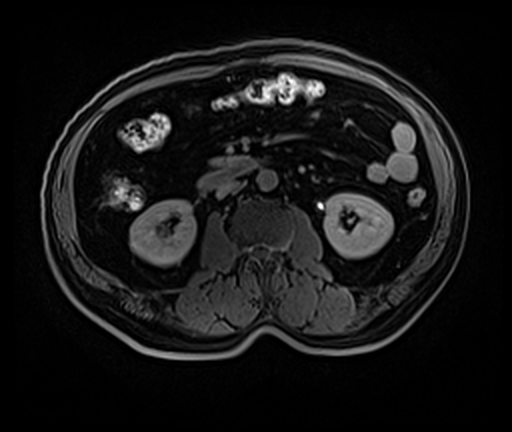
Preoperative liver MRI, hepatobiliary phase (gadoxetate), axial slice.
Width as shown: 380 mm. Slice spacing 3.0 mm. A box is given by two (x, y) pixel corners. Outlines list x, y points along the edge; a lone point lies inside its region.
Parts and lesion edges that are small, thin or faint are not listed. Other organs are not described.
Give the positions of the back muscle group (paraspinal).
The right back muscle group (paraspinal) lies at (176, 274)-(261, 335). The left back muscle group (paraspinal) is seen at (272, 272)-(353, 333).